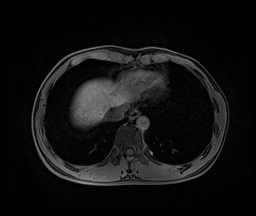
Gd-EOB-DTPA MRI, hepatobiliary phase, before liver resection: 8 axial images, cranial to caudal.
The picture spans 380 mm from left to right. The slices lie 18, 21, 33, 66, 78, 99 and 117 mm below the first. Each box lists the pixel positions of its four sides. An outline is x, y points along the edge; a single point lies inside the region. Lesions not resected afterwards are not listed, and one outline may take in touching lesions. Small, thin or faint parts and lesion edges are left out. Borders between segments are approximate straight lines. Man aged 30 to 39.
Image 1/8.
Cuts segments II, IV, VII and VIII.
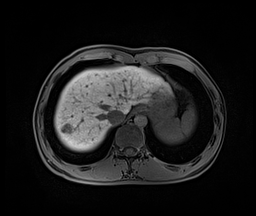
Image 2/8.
Cuts segments I, II, IV, VII and VIII. Hepatic lesion at left=61, top=123, right=73, bottom=133, in segment VII, measuring 21 mm on this slice, hypointense to the surrounding liver.
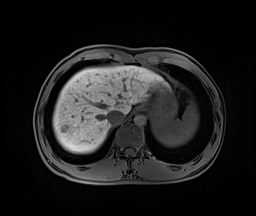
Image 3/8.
Cuts segments I, II, IV, VII and VIII. Hepatic lesion at left=61, top=125, right=68, bottom=132, in segment VII, measuring 14 mm on this slice, hypointense relative to the liver.
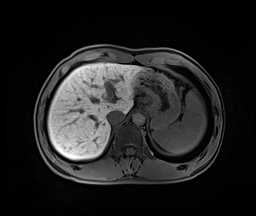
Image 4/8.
Cuts segments I, III, IV, VII and VIII.
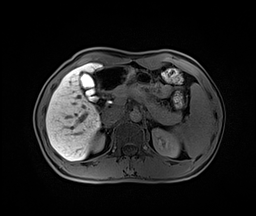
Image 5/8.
Cuts segments IV, V and VI.
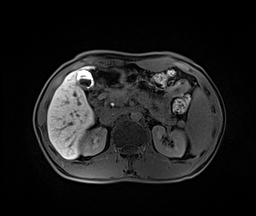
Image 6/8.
Cuts segments V and VI.
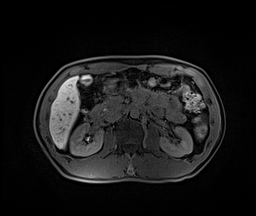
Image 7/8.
Cuts segments V and VI.
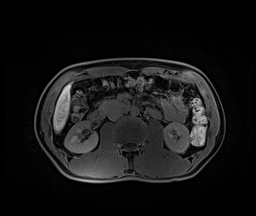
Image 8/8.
Cuts the liver.
Summary: hepatic lesion in segment VII, up to 21 mm across; later resected. Pathology after resection: hepatocellular carcinoma. Non-tumoral liver on pathology: fibrosis or cirrhosis.